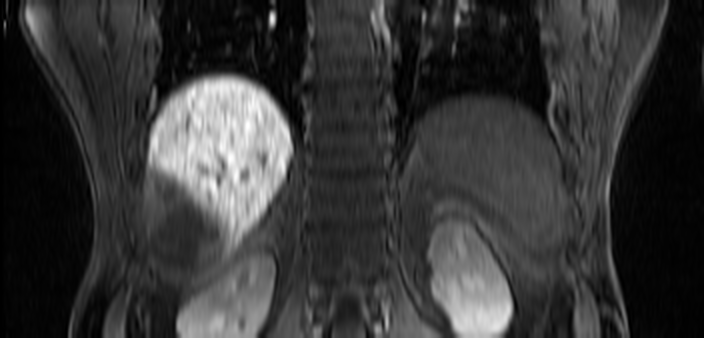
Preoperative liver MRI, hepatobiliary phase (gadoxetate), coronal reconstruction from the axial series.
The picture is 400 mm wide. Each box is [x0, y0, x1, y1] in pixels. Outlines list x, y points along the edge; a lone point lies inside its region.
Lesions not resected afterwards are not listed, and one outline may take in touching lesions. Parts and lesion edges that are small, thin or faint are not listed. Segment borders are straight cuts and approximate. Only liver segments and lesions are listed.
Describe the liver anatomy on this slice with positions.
Segment VI is seen at [146, 148, 293, 279]. Segment VII occupies [148, 74, 291, 147]. Hepatic lesion: [148, 169, 219, 274], lying in segment VI, 66 mm across on this slice, darker than the surrounding parenchyma.